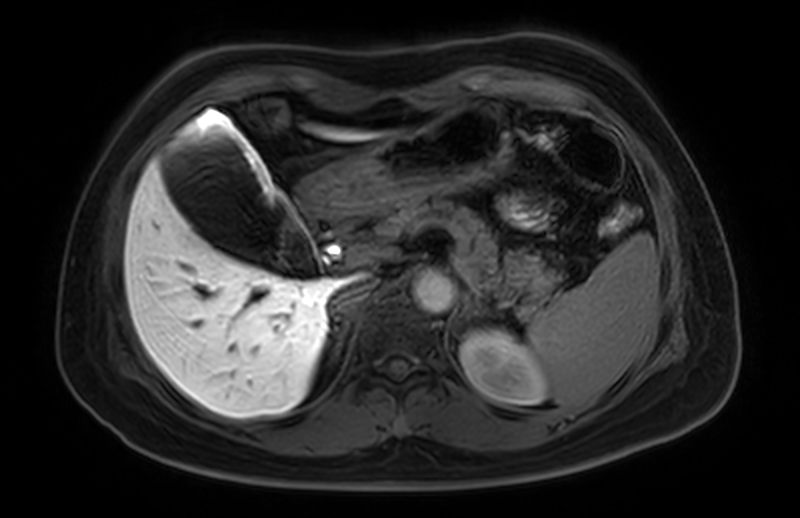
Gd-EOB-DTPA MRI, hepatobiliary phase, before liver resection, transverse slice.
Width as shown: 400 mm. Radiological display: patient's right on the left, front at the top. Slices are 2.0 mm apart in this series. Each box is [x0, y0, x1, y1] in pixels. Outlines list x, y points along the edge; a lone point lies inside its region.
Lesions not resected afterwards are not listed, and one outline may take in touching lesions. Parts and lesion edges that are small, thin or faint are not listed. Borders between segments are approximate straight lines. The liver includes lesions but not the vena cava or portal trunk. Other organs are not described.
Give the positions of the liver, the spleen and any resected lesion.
The liver lies at outline 150,164 157,164 165,193 177,213 216,252 282,280 329,280 335,284 325,298 327,327 307,389 289,409 249,417 218,413 186,393 144,347 126,293 124,244 130,206 140,178 and outline 304,122 315,122 316,124 325,124 328,128 353,130 354,132 393,130 395,133 387,137 376,137 375,139 352,139 351,141 344,141 343,139 332,139 331,137 324,137 317,133 310,133 302,127. The spleen lies at outline 636,234 649,238 653,258 653,299 647,331 633,357 621,366 603,391 592,393 579,403 562,405 556,388 552,387 550,372 534,351 534,324 564,296 585,288 598,273 600,264.
No resected lesion lies on this slice.